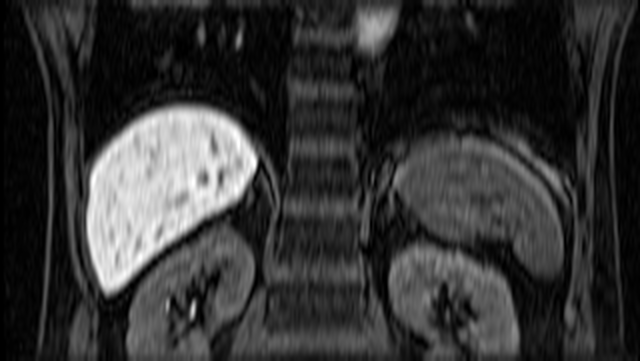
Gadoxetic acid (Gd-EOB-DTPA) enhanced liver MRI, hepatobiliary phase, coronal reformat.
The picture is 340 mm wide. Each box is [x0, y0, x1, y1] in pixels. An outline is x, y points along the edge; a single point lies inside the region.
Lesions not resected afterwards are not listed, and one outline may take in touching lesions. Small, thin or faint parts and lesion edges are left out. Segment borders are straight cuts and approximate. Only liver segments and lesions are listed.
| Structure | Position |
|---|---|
| segment 6 | (137, 207) |
| segment 7 | (165, 132) |
No resected lesion lies on this slice.